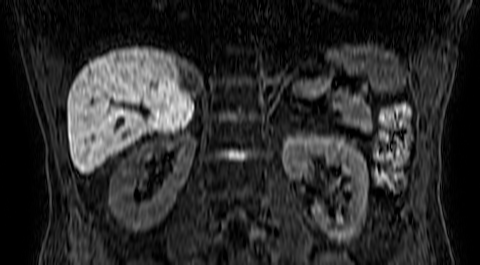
Gadoxetic acid (Gd-EOB-DTPA) enhanced liver MRI, hepatobiliary phase, coronal reformatted image.
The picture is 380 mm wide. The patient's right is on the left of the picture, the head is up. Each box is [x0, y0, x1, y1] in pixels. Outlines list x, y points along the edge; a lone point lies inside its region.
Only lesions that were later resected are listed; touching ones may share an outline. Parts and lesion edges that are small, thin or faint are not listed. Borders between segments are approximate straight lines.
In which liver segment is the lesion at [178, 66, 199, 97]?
S7.
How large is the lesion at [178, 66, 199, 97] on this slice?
About 26 mm.
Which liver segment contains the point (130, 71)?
S7.
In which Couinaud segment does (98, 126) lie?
S6.
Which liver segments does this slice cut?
S6 and S7.
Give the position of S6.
Outline 69,96 195,96 195,100 190,118 183,128 166,130 165,133 163,130 143,133 125,148 109,155 92,171 80,171 75,166 69,145.
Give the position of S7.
Outline 121,48 159,50 160,53 171,53 173,58 180,58 189,66 195,66 201,71 202,76 197,92 195,95 69,95 74,81 89,63 95,58 106,56 107,53.